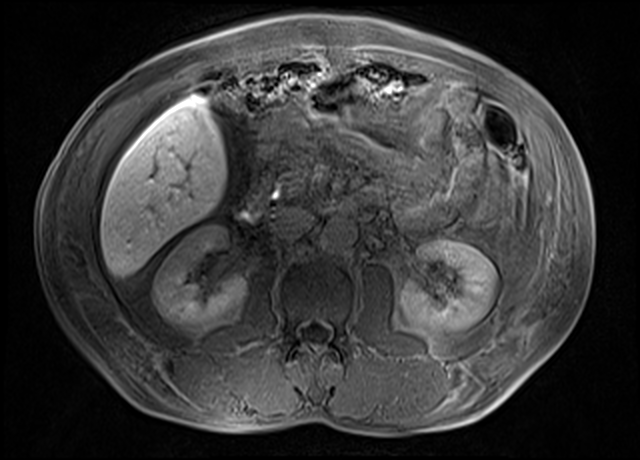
Hepatobiliary-phase MRI of the liver with Gd-EOB-DTPA, transverse slice.
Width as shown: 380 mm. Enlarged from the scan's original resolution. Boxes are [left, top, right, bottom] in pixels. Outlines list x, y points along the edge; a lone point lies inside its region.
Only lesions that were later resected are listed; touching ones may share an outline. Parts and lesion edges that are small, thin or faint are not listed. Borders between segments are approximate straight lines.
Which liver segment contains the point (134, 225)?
S6.
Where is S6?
Outline 110,186 156,196 187,196 213,205 205,215 166,239 135,271 116,275 108,267 102,249 102,208.
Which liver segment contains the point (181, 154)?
S5.
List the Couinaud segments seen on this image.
S5 and S6.
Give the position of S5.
Outline 190,98 199,98 205,104 221,142 225,179 217,201 210,203 187,195 156,195 110,185 120,160 136,140 162,114.